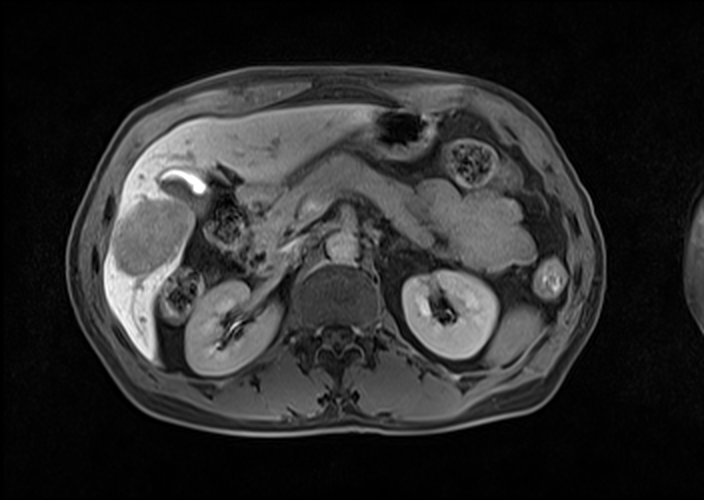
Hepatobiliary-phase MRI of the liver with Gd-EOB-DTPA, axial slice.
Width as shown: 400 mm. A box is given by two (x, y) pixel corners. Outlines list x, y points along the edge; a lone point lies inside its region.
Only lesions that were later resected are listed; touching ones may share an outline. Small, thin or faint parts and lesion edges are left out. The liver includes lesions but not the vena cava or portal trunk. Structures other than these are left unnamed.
Located structures:
- Liver: outline (318, 104) (375, 104) (377, 113) (369, 125) (314, 153) (279, 181) (246, 181) (235, 167) (225, 165) (170, 167) (155, 176) (168, 196) (189, 204) (193, 227) (179, 263) (159, 284) (153, 298) (153, 335) (159, 360) (154, 365) (136, 349) (104, 295) (104, 260) (134, 160) (152, 142) (190, 120) (235, 122) (256, 112)
- Spleen: outline (520, 312) (535, 314) (537, 318) (535, 333) (531, 334) (531, 337) (513, 357) (505, 361) (492, 359) (490, 355) (492, 340) (496, 339) (500, 324) (503, 324) (508, 319) (508, 316)
- Right paraspinal musculature: outline (284, 358) (291, 358) (302, 376) (310, 370) (327, 376) (329, 387) (315, 400) (315, 413) (304, 417) (290, 407) (281, 417) (254, 417) (226, 411) (214, 403) (212, 394) (218, 390) (242, 384) (255, 386) (260, 374)
- Left paraspinal musculature: outline (380, 354) (401, 360) (420, 378) (427, 376) (451, 384) (457, 392) (457, 401) (445, 411) (423, 417) (394, 417) (389, 411) (362, 413) (356, 407) (360, 394) (348, 391) (342, 378) (350, 366) (371, 372)
- Liver lesion: outline (156, 198) (177, 198) (189, 204) (187, 237) (145, 275) (124, 275) (114, 263) (114, 232) (130, 210); measuring 55 mm on this slice; darker than the surrounding parenchyma